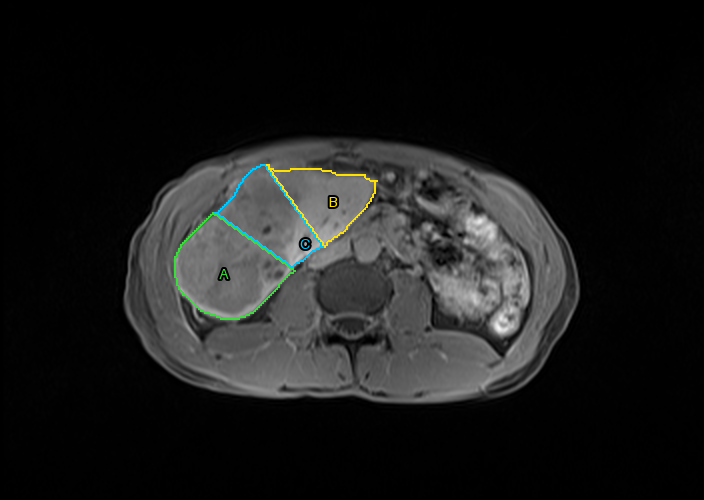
Gd-EOB-DTPA MRI, hepatobiliary phase, before liver resection, axial slice, with lettered outlines.
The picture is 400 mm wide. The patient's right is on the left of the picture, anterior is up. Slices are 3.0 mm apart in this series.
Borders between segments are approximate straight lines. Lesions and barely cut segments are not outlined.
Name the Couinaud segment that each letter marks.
A: segment VI
B: segment IV
C: segment V